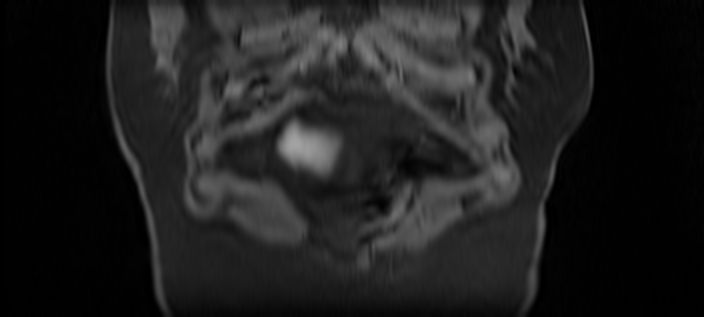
Preoperative liver MRI, hepatobiliary phase (gadoxetate), coronal reformat.
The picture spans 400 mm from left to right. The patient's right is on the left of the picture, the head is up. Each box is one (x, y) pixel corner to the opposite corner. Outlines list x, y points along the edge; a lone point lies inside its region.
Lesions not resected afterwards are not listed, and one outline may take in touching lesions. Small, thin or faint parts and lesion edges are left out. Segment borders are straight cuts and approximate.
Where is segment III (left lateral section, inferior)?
Outline 291,127 298,127 301,132 314,132 317,137 328,137 335,144 328,168 311,168 308,163 293,163 286,157 282,144.
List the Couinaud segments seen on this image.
Segment III.
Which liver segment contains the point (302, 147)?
Segment III (left lateral section, inferior).